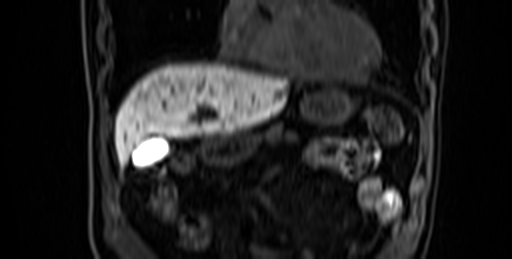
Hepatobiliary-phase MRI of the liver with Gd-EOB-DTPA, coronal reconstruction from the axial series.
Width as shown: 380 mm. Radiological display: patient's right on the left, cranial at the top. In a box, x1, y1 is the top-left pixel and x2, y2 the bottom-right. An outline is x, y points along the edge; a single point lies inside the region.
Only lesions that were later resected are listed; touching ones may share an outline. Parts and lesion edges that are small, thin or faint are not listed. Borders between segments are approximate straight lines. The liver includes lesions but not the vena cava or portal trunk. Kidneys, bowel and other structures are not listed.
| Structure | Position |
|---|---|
| liver | outline 162,65 225,65 227,69 249,69 251,73 274,73 277,77 287,78 285,99 279,112 273,112 247,128 239,128 236,133 202,133 200,137 165,137 163,133 150,133 131,146 131,152 122,164 116,148 116,118 120,106 139,81 |
No resected lesion lies on this slice.